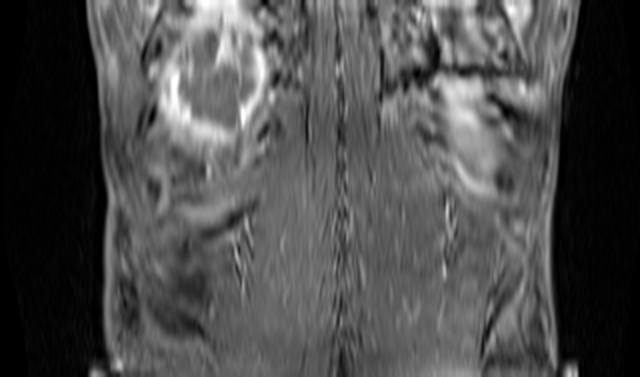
Gd-EOB-DTPA MRI, hepatobiliary phase, before liver resection, coronal reformatted image.
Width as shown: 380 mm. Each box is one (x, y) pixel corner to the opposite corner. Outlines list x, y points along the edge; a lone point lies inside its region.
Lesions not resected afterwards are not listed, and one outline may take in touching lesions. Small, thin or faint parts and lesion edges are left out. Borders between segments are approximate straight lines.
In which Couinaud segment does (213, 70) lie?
Couinaud segment VII.
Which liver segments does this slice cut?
Couinaud segment VII.
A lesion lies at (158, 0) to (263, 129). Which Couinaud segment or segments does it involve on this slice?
Couinaud segment VII.
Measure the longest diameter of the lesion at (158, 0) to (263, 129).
About 82 mm.
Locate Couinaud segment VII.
(158, 0) to (267, 140).